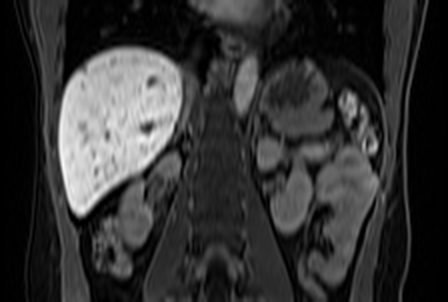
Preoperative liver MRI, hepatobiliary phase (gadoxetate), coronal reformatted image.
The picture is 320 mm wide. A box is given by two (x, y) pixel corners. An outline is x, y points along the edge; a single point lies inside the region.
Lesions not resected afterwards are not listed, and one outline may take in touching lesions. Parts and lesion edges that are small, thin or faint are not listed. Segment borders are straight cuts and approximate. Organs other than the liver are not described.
Segment VI: outline (60, 117) (177, 117) (177, 120) (171, 137) (167, 139) (167, 145) (157, 150) (140, 171) (133, 171) (119, 179) (116, 184) (112, 184) (93, 202) (86, 213) (75, 213) (68, 200) (60, 162). Segment VII: outline (115, 46) (142, 46) (144, 50) (156, 50) (159, 55) (169, 59) (181, 80) (181, 103) (177, 116) (60, 116) (64, 93) (74, 72) (84, 67) (94, 55) (100, 55) (103, 50) (113, 50).